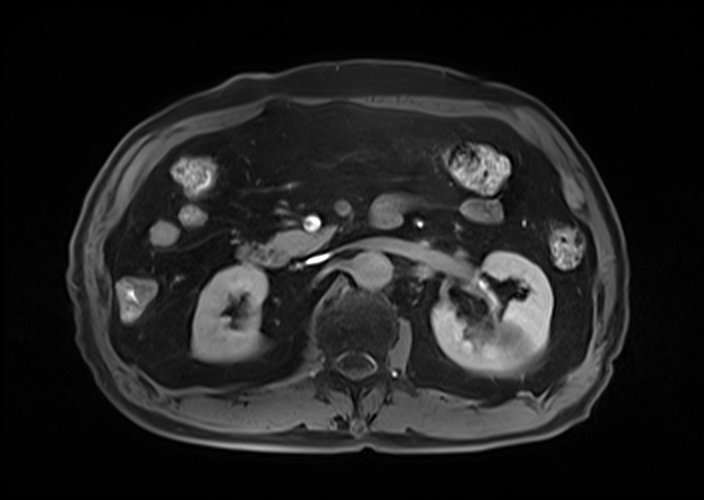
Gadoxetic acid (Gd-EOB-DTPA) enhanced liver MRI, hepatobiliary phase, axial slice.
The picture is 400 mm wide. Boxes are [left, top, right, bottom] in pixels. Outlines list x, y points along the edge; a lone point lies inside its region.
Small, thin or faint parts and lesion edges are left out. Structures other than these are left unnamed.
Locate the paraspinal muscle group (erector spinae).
The right paraspinal muscle group (erector spinae) lies at [184, 382, 351, 431]. Left paraspinal muscle group (erector spinae): [362, 386, 533, 435].